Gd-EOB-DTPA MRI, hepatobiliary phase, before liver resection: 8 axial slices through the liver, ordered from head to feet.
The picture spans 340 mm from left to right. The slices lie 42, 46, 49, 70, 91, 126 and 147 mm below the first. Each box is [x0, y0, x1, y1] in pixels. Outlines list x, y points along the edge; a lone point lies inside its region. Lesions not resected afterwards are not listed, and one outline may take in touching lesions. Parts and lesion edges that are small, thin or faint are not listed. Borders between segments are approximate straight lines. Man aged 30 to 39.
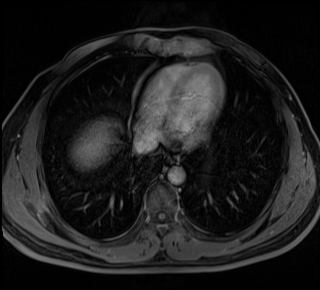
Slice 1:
Seen here: segment VIII.
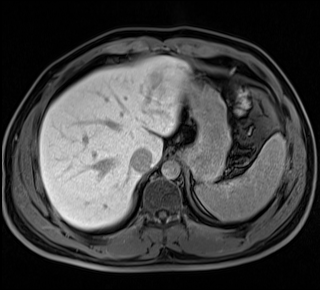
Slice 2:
Seen here: segments I, II, IV, VII and VIII. Hepatic lesion at [147, 69, 163, 89], located in segment II, 24 mm across on this slice.
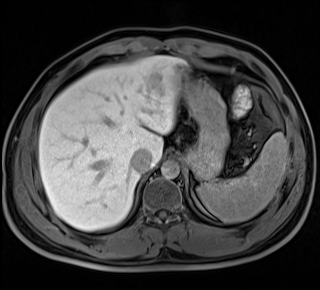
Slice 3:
Seen here: segments I, II, IV, VII and VIII. Hepatic lesion at [148, 71, 165, 96], located in segment II, longest diameter 29 mm here, darker than the surrounding parenchyma.
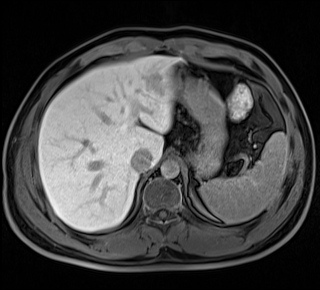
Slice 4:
Seen here: segments I, II, IV, VII and VIII. Hepatic lesion at [142, 71, 164, 97], lying in segment II, measuring 32 mm on this slice.
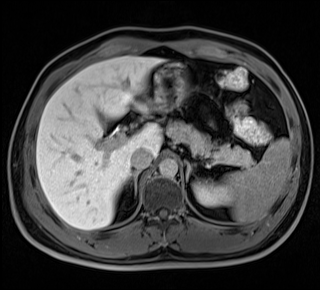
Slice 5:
Seen here: segments I, III, IV, V and VI.
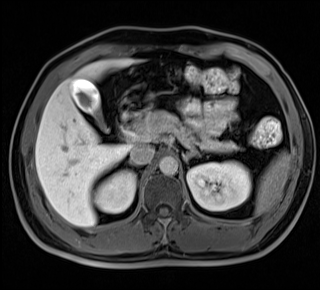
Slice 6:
Seen here: segments III, IV, V and VI.
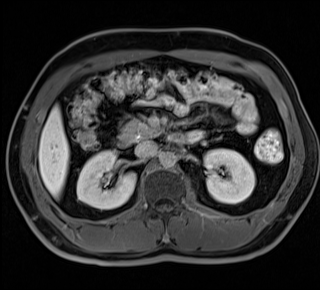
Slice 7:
Seen here: the liver.
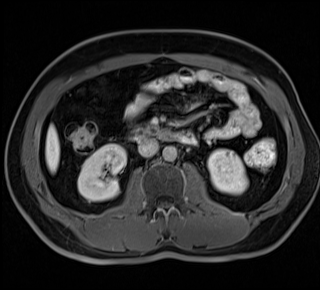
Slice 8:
Seen here: the liver.
Impression: hepatic lesion in segment II, up to 32 mm across; later resected. Pathology result on record: hepatocellular carcinoma.